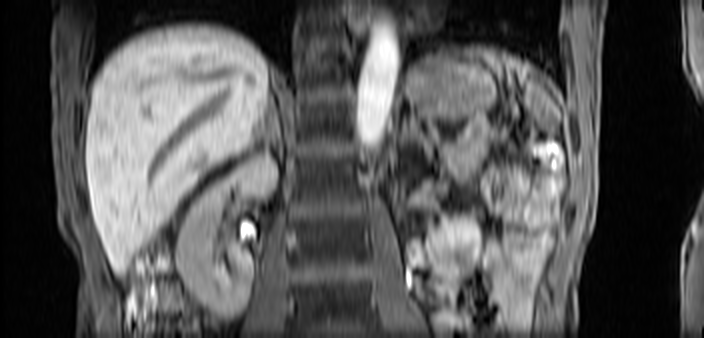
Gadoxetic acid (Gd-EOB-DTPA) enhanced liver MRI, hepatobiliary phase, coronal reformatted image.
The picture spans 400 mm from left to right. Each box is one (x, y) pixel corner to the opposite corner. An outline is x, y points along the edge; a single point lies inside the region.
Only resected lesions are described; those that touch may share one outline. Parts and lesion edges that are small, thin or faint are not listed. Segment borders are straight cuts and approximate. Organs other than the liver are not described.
Segment V: (98, 155). Segment VI lies at (130, 204). Segment VII is seen at (239, 102). Segment VIII: (153, 91).
This slice passes through no resected lesion.